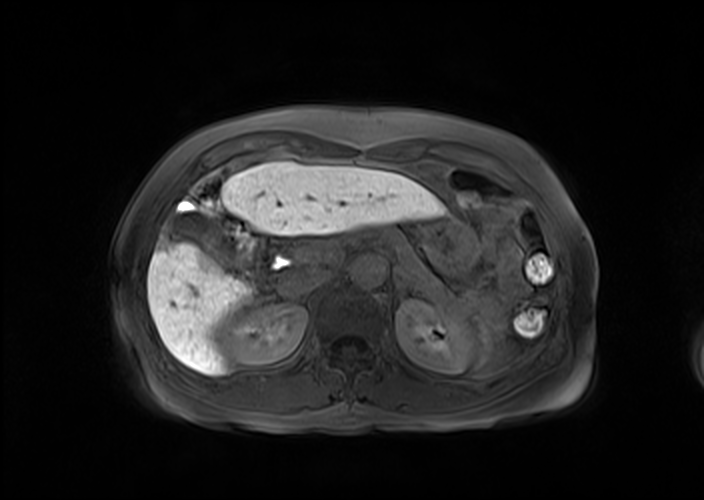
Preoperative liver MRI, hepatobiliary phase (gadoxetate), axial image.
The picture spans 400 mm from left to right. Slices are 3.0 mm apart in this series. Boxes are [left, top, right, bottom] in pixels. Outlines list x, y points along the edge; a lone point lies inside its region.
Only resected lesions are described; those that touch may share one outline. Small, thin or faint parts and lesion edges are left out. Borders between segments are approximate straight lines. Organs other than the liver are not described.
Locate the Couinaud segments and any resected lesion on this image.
Segment III (left lateral section, inferior) occupies [222, 162, 445, 235]. Segment V (right anterior section, inferior) lies at [148, 232, 247, 303]. Segment VI (right posterior section, inferior): outline 242,294 247,297 236,301 211,330 211,345 223,366 221,373 213,375 186,365 166,347 150,311 150,304 154,302.
No lesion that was later resected is cut by this slice.